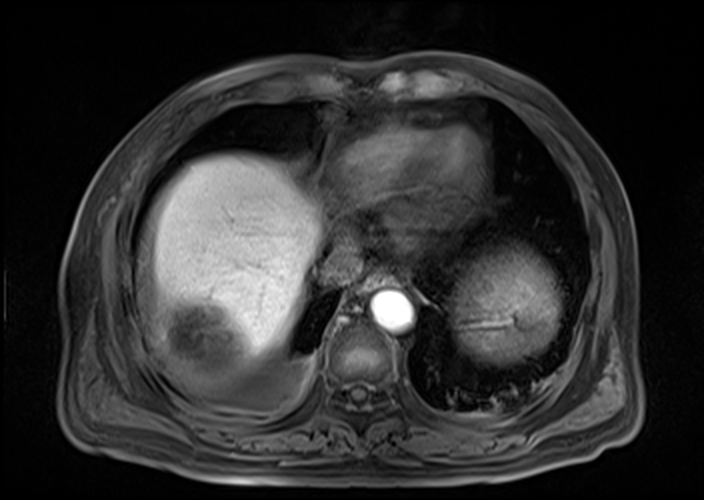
Gd-EOB-DTPA MRI, hepatobiliary phase, before liver resection, axial slice.
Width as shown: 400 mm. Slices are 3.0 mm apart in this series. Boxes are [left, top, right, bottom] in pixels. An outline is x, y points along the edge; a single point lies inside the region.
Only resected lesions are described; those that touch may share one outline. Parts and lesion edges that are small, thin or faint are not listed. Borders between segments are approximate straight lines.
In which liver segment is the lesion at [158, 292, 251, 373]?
Segment VII.
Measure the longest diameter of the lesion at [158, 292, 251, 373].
About 54 mm.
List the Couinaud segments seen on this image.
Segments IV, VII and VIII.
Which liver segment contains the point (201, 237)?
Segment VIII (right anterior section, superior).
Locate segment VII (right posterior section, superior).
Outline 156,282 301,283 293,304 287,343 256,365 247,381 217,395 204,397 188,391 166,375 152,351 150,306 156,295.